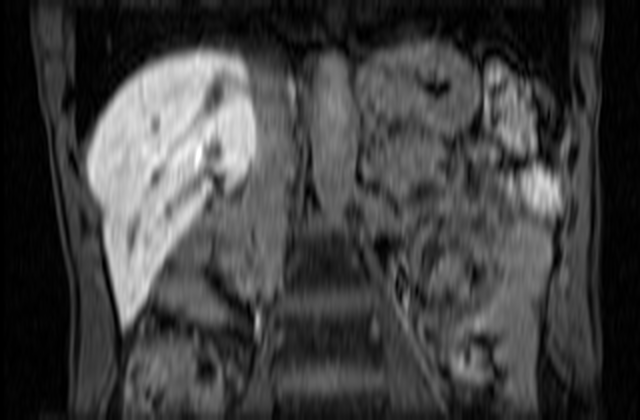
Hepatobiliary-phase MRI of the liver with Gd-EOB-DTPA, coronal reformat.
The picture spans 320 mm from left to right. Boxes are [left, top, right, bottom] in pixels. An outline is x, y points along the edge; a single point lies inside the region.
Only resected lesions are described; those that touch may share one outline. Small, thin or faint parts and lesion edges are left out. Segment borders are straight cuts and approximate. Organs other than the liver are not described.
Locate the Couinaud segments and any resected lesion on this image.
Segment 5: (150, 190). Segment 7 lies at (209, 63). Segment 8 lies at (165, 102).